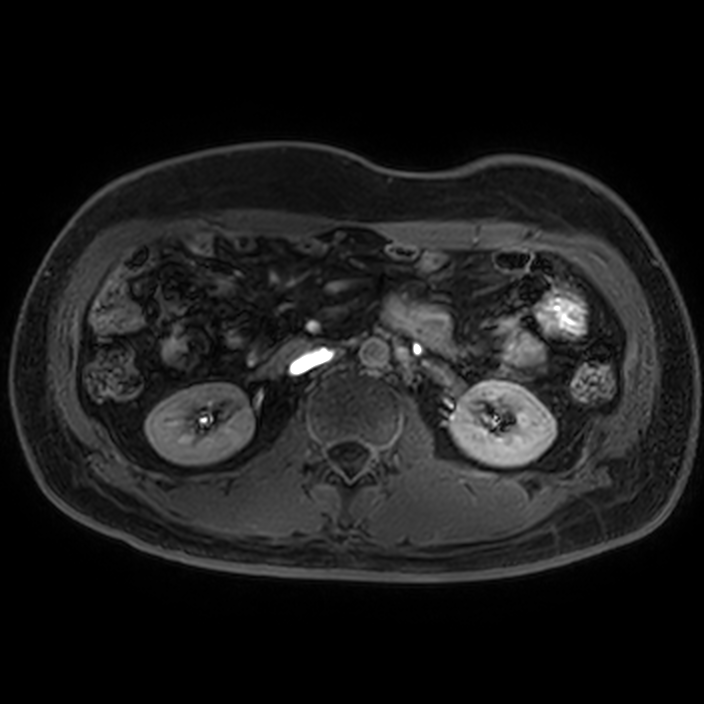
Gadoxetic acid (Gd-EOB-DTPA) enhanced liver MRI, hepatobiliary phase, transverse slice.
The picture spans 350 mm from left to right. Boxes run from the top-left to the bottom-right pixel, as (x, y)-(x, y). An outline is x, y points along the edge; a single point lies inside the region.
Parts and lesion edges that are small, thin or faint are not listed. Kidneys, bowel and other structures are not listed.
The right paraspinal muscle group lies at (166, 466)-(341, 535). The left paraspinal muscle group occupies (352, 466)-(531, 543).